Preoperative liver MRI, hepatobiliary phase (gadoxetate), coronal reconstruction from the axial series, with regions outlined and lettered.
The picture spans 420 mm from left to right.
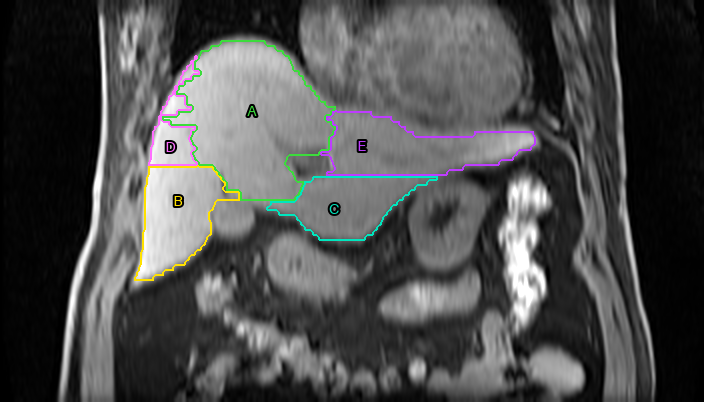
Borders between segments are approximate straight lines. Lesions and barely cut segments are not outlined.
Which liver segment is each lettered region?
A: segment 4
B: segment 5
C: segment 3
D: segment 8
E: segment 2